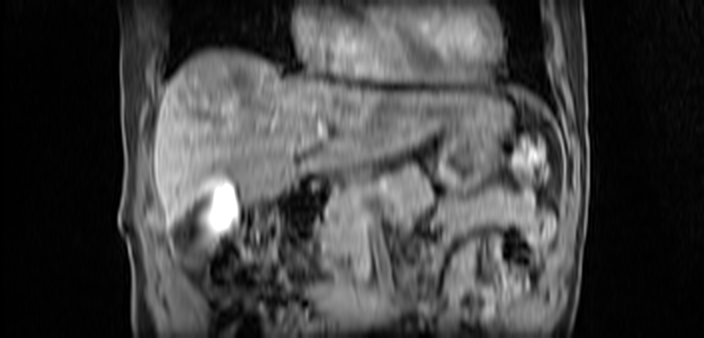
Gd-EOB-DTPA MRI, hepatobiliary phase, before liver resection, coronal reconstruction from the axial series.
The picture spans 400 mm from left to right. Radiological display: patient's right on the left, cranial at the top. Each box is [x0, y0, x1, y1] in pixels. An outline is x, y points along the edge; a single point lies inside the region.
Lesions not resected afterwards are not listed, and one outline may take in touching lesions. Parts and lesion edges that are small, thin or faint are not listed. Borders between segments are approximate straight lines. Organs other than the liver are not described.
S2 is seen at (351, 113). S3: (333, 150). S4 lies at (272, 122). S5 is seen at (178, 175). S8 lies at (196, 117). Hepatic lesion: [182, 48, 273, 126], lying in S4 and S8, measuring 55 mm on this slice.